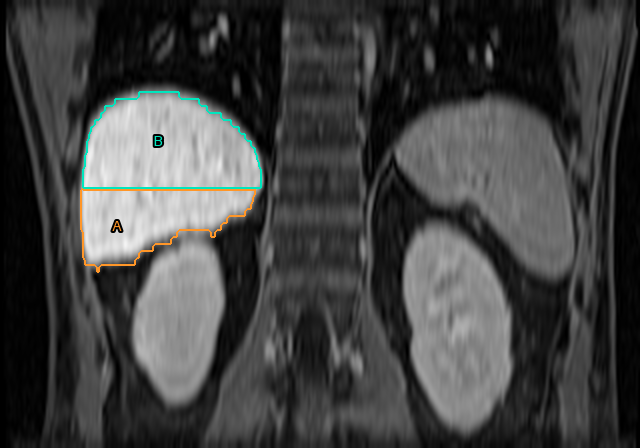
Gd-EOB-DTPA MRI, hepatobiliary phase, before liver resection, coronal reformat, with lettered outlines.
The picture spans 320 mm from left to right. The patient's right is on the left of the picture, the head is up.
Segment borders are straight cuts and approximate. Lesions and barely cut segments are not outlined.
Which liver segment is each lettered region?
A: segment VI
B: segment VII